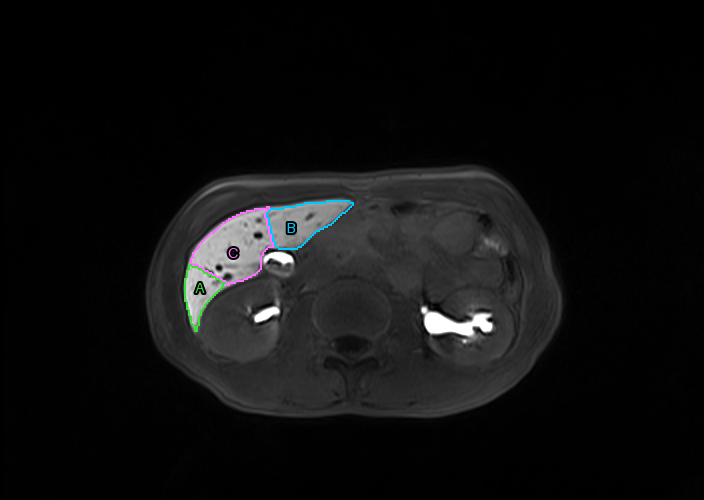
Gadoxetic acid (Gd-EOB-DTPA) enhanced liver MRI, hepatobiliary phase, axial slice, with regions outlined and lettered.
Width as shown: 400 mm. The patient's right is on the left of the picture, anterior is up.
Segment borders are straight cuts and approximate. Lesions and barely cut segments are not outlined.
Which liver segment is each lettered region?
A: Couinaud segment VI
B: Couinaud segment IV
C: Couinaud segment V